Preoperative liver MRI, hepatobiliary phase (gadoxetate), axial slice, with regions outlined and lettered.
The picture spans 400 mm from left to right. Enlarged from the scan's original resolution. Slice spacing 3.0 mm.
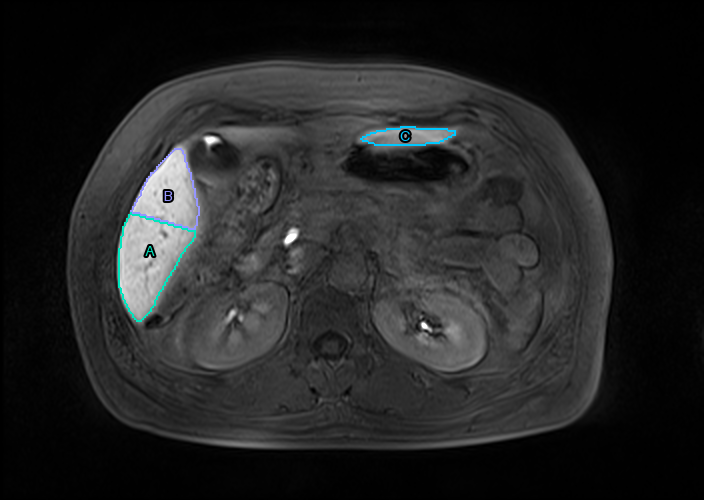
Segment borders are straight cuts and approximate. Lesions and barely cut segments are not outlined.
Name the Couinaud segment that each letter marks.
A: segment 6
B: segment 5
C: segment 3